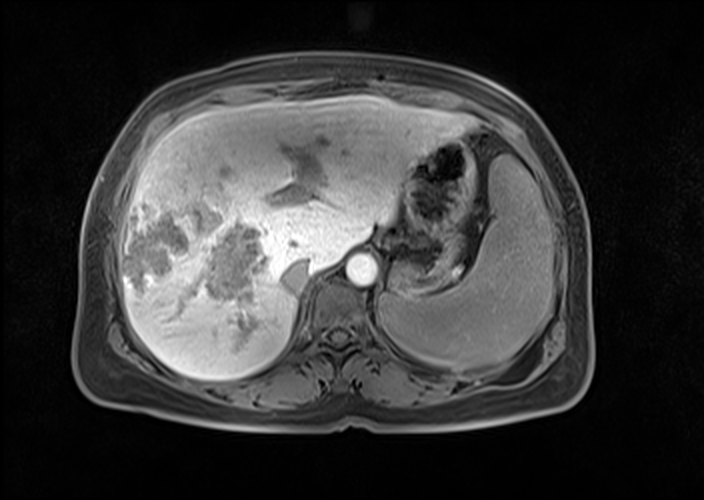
Preoperative liver MRI, hepatobiliary phase (gadoxetate), axial image.
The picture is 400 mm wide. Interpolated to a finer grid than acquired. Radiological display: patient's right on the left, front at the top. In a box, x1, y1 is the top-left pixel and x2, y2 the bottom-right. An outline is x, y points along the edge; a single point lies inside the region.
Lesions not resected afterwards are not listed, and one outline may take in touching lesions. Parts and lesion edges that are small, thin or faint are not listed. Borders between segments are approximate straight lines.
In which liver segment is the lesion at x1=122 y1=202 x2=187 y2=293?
Segment 8.
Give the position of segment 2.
Outline 340,94 371,94 420,108 435,106 461,110 477,120 455,141 438,145 415,162 401,192 397,217 391,225 376,225 371,219 328,201 328,188 334,176 322,159 314,98.
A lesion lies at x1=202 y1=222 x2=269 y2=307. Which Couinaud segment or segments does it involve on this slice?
Segment 8 with extension into segment 7.
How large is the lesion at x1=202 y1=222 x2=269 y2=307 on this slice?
About 49 mm.
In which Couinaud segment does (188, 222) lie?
Segment 8.
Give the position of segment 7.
Outline 278,276 281,276 287,293 297,300 289,339 263,371 245,377 194,381 170,369 138,339 124,311 124,290.
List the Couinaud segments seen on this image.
Segments 1, 2, 4, 7 and 8.